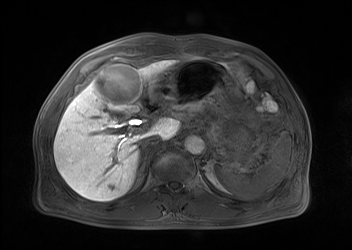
Preoperative liver MRI, hepatobiliary phase (gadoxetate), transverse slice.
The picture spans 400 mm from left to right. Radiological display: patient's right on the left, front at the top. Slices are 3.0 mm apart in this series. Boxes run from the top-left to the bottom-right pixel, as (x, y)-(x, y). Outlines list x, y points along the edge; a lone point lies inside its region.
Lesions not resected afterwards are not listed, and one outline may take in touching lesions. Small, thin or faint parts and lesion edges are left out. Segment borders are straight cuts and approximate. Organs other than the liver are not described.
Segment 1: outline (163, 118) (173, 118) (179, 122) (178, 129) (171, 137) (164, 139) (157, 134) (145, 135) (159, 120). Segment 3 occupies outline (166, 60) (171, 60) (173, 61) (173, 62) (149, 77) (146, 77) (141, 74) (140, 72) (141, 69) (147, 67) (151, 64) (160, 61) (165, 61). Segment 4 lies at outline (114, 64) (131, 66) (140, 73) (141, 94) (131, 104) (139, 107) (140, 110) (136, 113) (112, 111) (103, 101) (103, 108) (80, 94) (88, 86) (92, 84) (92, 81) (103, 68). Segment 7: outline (134, 144) (137, 144) (137, 160) (133, 180) (129, 188) (123, 194) (109, 200) (94, 200) (81, 195) (68, 184) (57, 168) (58, 166). Segment 8 occupies outline (79, 94) (99, 106) (107, 113) (109, 118) (113, 122) (114, 133) (119, 138) (129, 139) (137, 137) (137, 143) (57, 166) (54, 157) (54, 141) (56, 133) (65, 111). The lesion occupies outline (112, 65) (121, 65) (131, 68) (139, 74) (141, 79) (141, 89) (139, 94) (127, 104) (114, 104) (106, 101) (98, 93) (95, 87) (98, 73) (103, 68), located in segment 4, measuring 54 mm on this slice, hypointense to the surrounding liver.